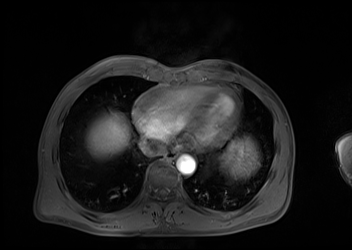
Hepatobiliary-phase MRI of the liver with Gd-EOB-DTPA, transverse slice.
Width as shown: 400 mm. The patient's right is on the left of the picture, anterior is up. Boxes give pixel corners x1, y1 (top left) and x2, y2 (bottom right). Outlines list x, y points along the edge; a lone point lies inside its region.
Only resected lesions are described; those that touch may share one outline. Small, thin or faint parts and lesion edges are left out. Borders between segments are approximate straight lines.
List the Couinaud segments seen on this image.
Segment VIII.
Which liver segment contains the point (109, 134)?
Segment VIII.